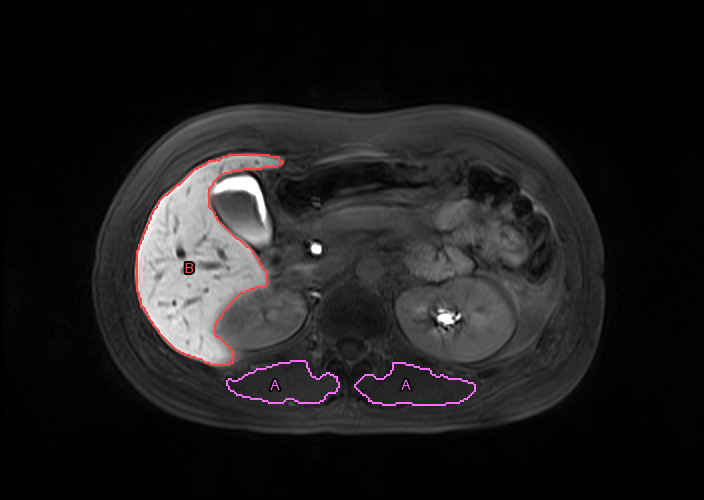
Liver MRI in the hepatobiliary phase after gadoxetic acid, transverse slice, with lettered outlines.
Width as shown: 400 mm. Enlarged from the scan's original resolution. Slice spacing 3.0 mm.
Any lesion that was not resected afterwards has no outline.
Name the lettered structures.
A: paraspinal muscle group (erector spinae)
B: liver